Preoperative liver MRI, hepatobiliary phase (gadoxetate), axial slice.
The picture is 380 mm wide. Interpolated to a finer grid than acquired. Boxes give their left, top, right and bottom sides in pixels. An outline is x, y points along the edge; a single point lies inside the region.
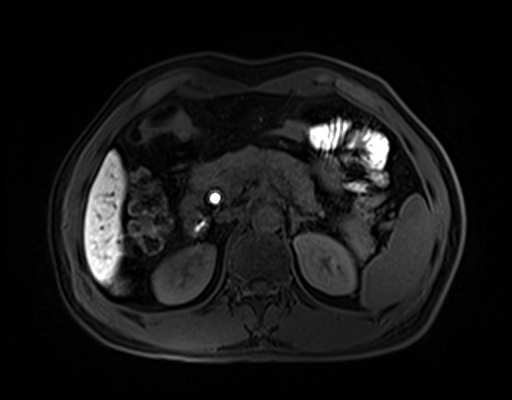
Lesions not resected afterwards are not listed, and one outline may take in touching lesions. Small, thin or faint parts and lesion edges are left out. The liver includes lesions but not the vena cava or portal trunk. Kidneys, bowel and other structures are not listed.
The liver lies at left=84, top=152, right=123, bottom=281. Spleen: outline (412, 196) (423, 200) (427, 215) (431, 218) (431, 239) (425, 267) (419, 281) (407, 293) (385, 305) (368, 307) (362, 303) (360, 297) (364, 274) (374, 260) (386, 253) (386, 248) (398, 227) (402, 208). The right paraspinal muscle group is seen at left=148, top=304, right=255, bottom=349. The left paraspinal muscle group is seen at left=264, top=304, right=377, bottom=347.
This slice passes through no resected lesion.